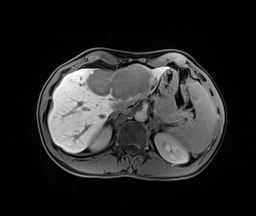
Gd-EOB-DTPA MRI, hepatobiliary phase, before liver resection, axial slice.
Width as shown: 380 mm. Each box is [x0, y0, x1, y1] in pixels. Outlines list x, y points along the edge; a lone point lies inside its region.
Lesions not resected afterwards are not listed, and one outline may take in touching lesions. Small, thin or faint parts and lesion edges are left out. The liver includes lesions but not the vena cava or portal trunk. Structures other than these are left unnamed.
{"liver": "outline 132,64 140,64 149,70 160,67 165,67 165,69 152,86 152,90 150,92 134,99 116,101 112,105 110,113 83,149 77,152 69,152 55,143 50,133 48,116 54,105 54,91 61,83 64,77 82,69 106,69 115,71 119,68 123,68", "spleen": "outline 189,78 198,81 203,86 212,100 215,111 216,127 213,138 199,152 188,150 181,141 173,134 175,126 196,120 195,107 186,84 186,81", "right paraspinal musculature": "[71, 155, 129, 172]", "left paraspinal musculature": "[133, 158, 189, 176]", "hepatic lesion": "[87, 64, 150, 99]; 96 mm across on this slice; hypointense to the surrounding liver"}